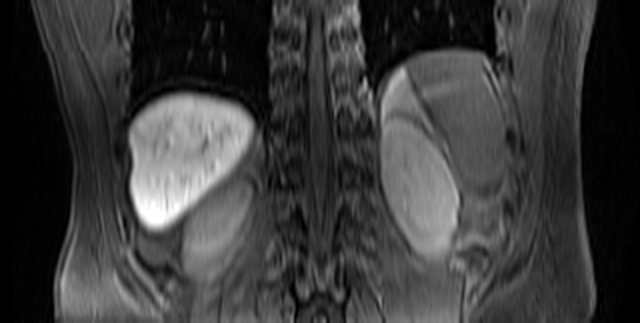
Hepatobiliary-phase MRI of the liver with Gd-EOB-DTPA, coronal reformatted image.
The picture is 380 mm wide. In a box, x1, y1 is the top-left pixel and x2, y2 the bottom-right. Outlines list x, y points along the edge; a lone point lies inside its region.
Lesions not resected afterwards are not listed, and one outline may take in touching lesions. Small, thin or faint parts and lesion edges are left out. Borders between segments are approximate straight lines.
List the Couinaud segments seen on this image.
S6 and S7.
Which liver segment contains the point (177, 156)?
S6.